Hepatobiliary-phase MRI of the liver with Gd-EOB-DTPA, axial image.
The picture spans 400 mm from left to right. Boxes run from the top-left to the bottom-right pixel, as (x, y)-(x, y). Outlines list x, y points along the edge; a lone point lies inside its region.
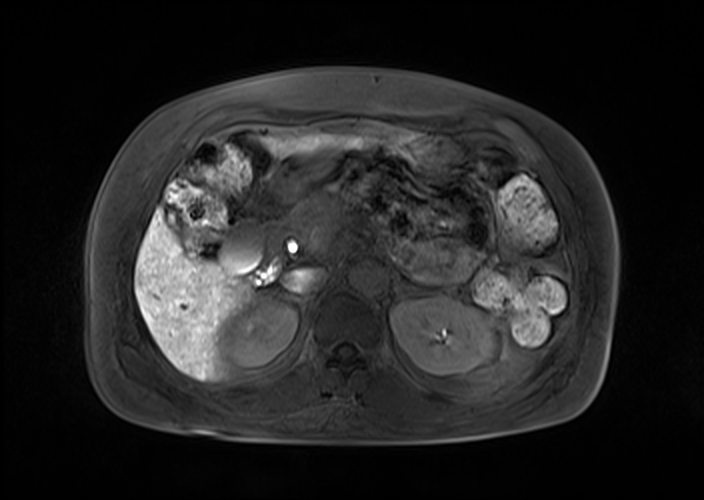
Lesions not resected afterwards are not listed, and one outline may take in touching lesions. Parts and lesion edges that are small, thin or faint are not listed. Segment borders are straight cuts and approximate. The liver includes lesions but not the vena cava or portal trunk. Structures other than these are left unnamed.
On this slice:
- Liver: outline (158, 206) (163, 208) (165, 223) (179, 240) (188, 260) (213, 262) (224, 274) (247, 286) (247, 305) (223, 324) (217, 336) (225, 366) (225, 379) (217, 383) (188, 377) (166, 359) (134, 299) (136, 258) and outline (300, 134) (339, 134) (340, 136) (355, 136) (356, 138) (361, 136) (363, 138) (363, 147) (361, 149) (355, 147) (322, 147) (305, 153) (296, 153) (291, 157) (276, 157) (260, 141) (262, 136) (267, 136) (268, 138) (279, 138) (284, 142) (291, 142)
- Right back muscle group (paraspinal): (295, 390)
- Left back muscle group (paraspinal): (392, 397)
No resected lesion lies on this slice.